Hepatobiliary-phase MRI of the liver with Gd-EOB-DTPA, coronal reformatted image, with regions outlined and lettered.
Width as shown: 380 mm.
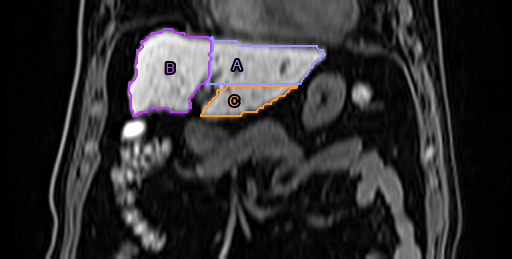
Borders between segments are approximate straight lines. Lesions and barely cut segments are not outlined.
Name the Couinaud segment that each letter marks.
A: segment 2
B: segment 4
C: segment 3